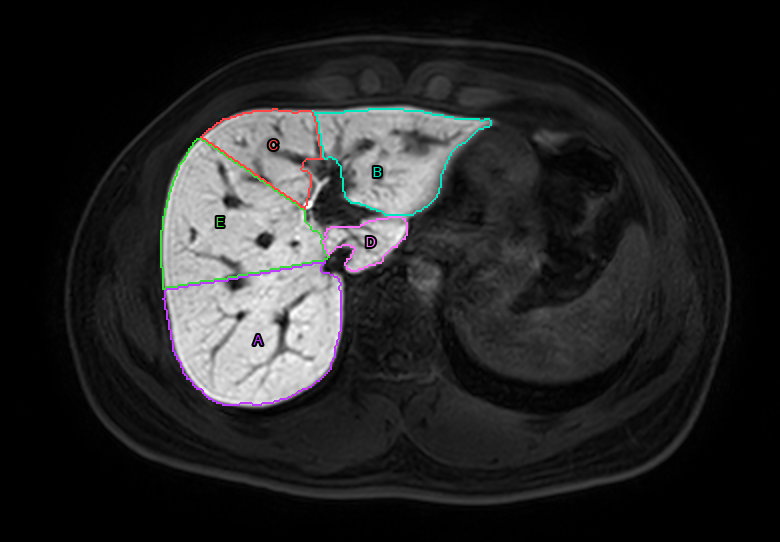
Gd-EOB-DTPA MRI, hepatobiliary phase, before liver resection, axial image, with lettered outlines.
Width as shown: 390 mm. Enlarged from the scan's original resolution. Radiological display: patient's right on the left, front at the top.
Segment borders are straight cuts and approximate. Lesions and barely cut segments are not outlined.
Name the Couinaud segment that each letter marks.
A: segment 7
B: segment 3
C: segment 4
D: segment 1
E: segment 8